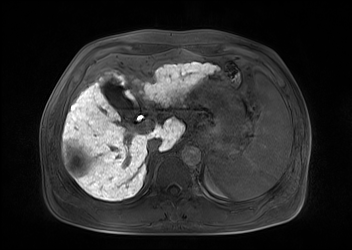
Preoperative liver MRI, hepatobiliary phase (gadoxetate), axial slice.
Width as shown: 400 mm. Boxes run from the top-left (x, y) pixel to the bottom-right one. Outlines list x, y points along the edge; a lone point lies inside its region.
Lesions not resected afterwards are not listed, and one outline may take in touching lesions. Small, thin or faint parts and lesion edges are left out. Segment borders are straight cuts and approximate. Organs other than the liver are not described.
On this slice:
- S1: outline 171,116 175,117 184,125 184,130 181,134 181,137 177,141 174,142 168,150 160,151 159,147 161,145 161,140 157,137 149,139 147,136 151,131 156,127 160,126 166,119
- S3: outline 197,61 214,63 219,67 219,70 210,74 188,92 186,97 182,101 175,101 168,107 163,107 155,102 155,70 159,66 166,63 189,63
- S4: outline 134,78 137,78 142,81 147,81 151,83 154,82 154,101 149,99 145,99 139,95 139,94 135,90 133,86 133,79
- S5: outline 96,82 98,83 99,89 106,102 118,115 118,123 124,130 132,137 137,135 145,135 147,137 145,148 63,147 62,138 64,127 66,117 71,107 77,101 81,93
- S6: outline 63,148 145,149 147,152 147,155 144,159 146,169 145,181 141,189 135,195 125,200 101,200 95,198 68,172 64,164
- Liver lesion: outline 68,142 72,142 81,147 91,160 88,171 82,177 74,176 64,164 63,147; lying in S6; measuring 44 mm on this slice; hypointense relative to the liver